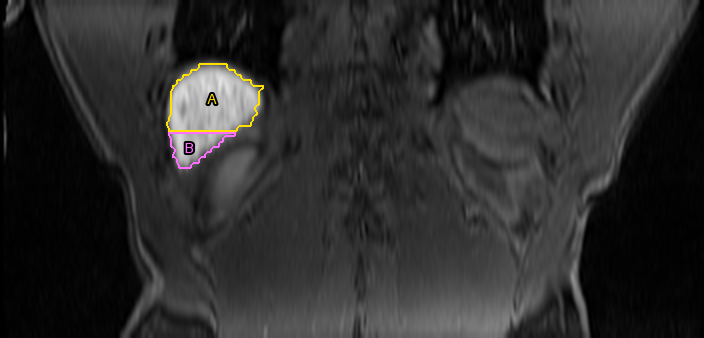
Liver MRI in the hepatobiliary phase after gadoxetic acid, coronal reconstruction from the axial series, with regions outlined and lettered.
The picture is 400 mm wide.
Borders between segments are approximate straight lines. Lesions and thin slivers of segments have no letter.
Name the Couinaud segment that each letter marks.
A: segment VII
B: segment VI